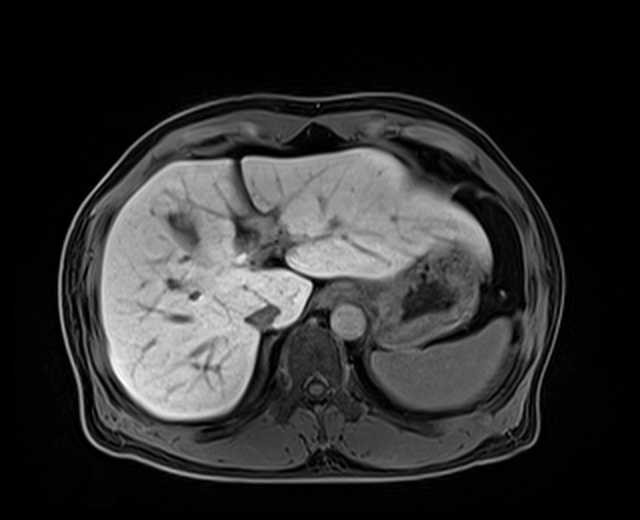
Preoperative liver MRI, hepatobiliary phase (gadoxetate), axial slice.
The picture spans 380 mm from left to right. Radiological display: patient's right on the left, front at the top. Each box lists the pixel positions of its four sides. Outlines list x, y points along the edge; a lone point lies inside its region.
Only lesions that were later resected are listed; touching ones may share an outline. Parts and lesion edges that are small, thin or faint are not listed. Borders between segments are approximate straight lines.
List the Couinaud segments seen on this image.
Segments I, II, IV, VII and VIII.
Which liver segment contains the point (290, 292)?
Segment I (caudate lobe).
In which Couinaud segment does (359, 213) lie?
Segment II (left lateral section, superior).
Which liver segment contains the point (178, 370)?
Segment VII (right posterior section, superior).